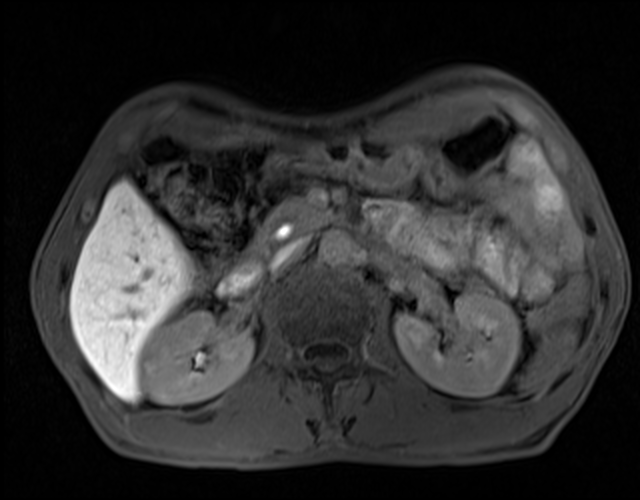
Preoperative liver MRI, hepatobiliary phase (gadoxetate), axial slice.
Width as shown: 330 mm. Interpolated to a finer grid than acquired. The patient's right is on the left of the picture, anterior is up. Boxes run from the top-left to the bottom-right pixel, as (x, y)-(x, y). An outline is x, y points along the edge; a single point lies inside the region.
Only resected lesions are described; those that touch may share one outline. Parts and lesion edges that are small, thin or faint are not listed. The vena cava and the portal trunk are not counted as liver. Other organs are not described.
The liver lies at outline (120, 176) (127, 176) (149, 202) (187, 252) (191, 266) (187, 295) (151, 332) (141, 350) (137, 364) (137, 381) (141, 387) (133, 407) (122, 403) (80, 355) (68, 309) (78, 256). The spleen occupies outline (564, 324) (573, 324) (577, 328) (577, 343) (573, 353) (547, 383) (537, 389) (524, 391) (520, 387) (520, 374) (530, 369) (544, 340). The right paraspinal muscle group lies at (261, 418). The left paraspinal muscle group is seen at (387, 412).
No lesion that was later resected is cut by this slice.